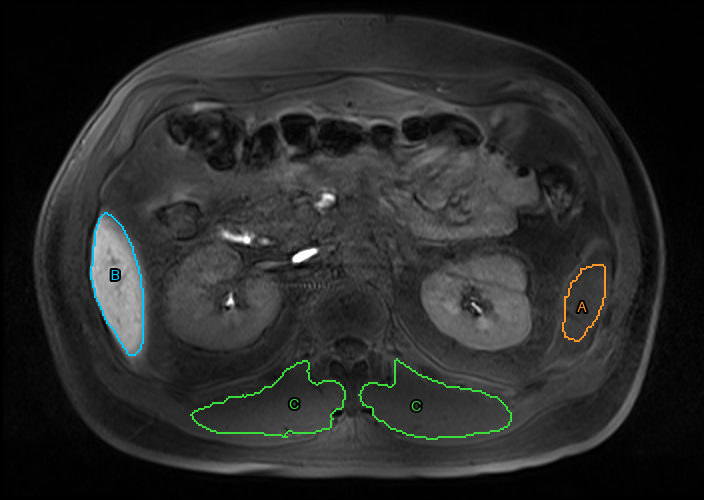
Gd-EOB-DTPA MRI, hepatobiliary phase, before liver resection, axial slice, with regions outlined and lettered.
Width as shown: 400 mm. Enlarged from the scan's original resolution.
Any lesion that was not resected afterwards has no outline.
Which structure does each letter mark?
A: spleen
B: liver
C: paraspinal muscle group